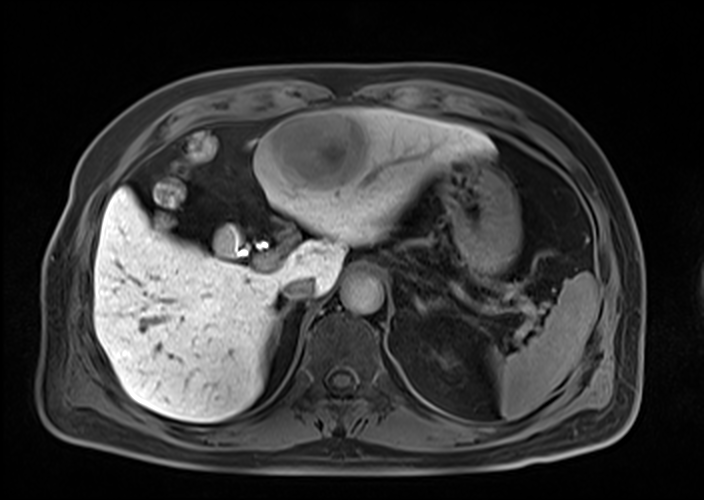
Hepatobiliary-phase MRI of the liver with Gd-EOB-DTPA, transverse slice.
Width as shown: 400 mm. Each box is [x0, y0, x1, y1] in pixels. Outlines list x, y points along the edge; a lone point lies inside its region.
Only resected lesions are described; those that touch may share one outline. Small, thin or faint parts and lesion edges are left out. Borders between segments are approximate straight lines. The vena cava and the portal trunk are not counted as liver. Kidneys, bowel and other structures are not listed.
{"liver": "outline 344,106 397,108 475,128 497,155 424,181 381,241 347,246 323,295 314,297 313,277 277,292 265,389 243,411 194,423 136,403 94,331 94,256 110,196 127,188 168,240 271,274 300,242 324,238 266,199 254,154 290,116", "spleen": "outline 578,276 589,280 591,313 575,357 569,360 565,373 533,407 528,407 525,413 504,413 502,400 498,399 498,368 506,360 519,356 544,331 562,290", "hepatic lesion": "outline 330,114 347,116 365,130 367,147 361,169 339,187 314,187 290,181 272,153 270,136 280,124 292,118; in segment 3; longest diameter 56 mm here; darker than the surrounding parenchyma"}